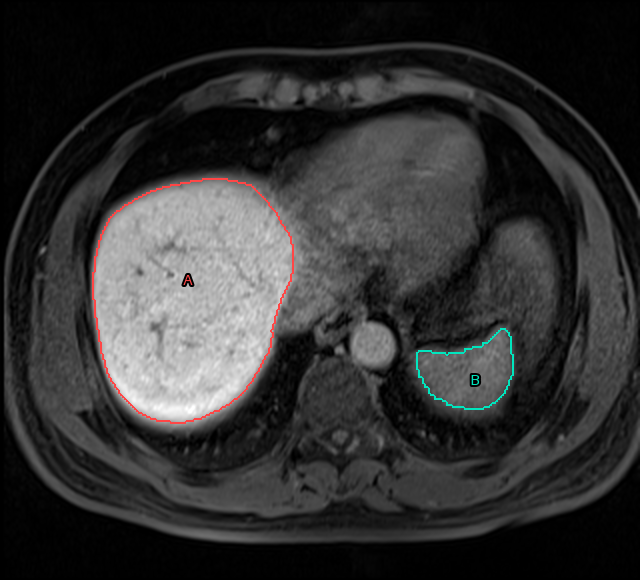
Preoperative liver MRI, hepatobiliary phase (gadoxetate), axial slice, with regions outlined and lettered.
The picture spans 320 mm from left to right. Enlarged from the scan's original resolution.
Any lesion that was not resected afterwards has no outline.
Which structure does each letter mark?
A: liver
B: spleen